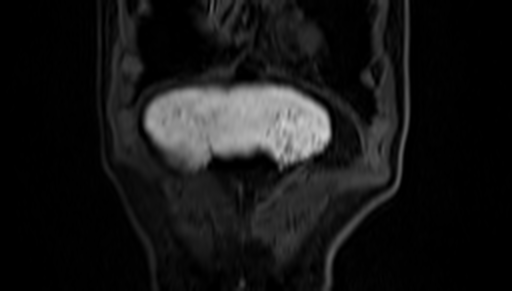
Liver MRI in the hepatobiliary phase after gadoxetic acid, coronal reformat.
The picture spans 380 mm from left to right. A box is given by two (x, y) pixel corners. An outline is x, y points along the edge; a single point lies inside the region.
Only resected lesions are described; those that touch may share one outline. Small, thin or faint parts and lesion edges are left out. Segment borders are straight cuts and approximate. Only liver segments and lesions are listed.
Findings:
- Segment II (left lateral section, superior): (218, 85)-(325, 116)
- Segment III (left lateral section, inferior): (206, 117)-(329, 161)
- Segment IV (left medial section): outline (175, 89) (222, 89) (225, 93) (217, 116) (207, 126) (205, 156) (202, 161) (193, 161) (191, 153) (181, 153) (180, 150) (186, 150) (188, 146) (180, 140) (156, 140) (154, 134) (146, 128) (146, 114) (152, 102)